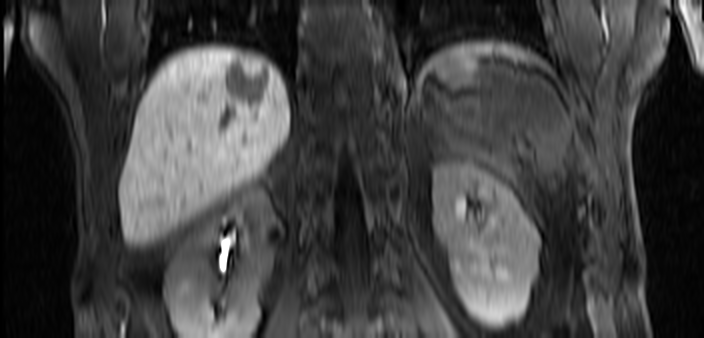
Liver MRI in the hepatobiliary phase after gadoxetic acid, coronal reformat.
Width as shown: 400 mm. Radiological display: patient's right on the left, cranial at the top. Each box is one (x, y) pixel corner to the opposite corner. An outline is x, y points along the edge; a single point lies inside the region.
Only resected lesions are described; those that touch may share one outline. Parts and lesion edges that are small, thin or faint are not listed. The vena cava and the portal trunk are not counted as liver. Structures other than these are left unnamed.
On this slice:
- Liver: (120, 48) to (289, 247)
- Spleen: (428, 69) to (571, 163)
- Focal liver lesion: (224, 53) to (269, 105); measuring 34 mm on this slice